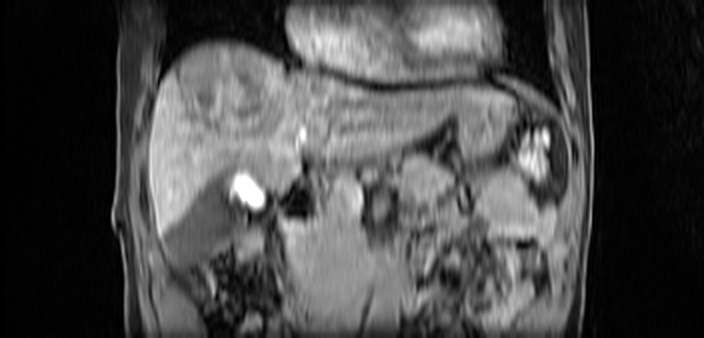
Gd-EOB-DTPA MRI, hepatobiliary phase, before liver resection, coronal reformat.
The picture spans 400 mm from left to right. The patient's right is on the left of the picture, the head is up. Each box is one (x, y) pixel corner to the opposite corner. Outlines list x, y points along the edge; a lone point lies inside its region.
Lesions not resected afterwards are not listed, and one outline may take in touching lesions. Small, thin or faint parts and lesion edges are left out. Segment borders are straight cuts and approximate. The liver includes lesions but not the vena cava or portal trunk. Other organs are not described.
The liver occupies outline 203,42 248,42 291,79 322,79 325,85 349,85 369,95 468,90 469,98 451,105 430,131 365,157 332,157 326,151 326,131 307,136 293,149 301,172 278,189 249,179 244,168 223,168 203,180 179,220 161,231 150,183 156,101 164,75. The hepatic lesion is seen at (174, 42) to (271, 126), located in S8, measuring 59 mm on this slice.